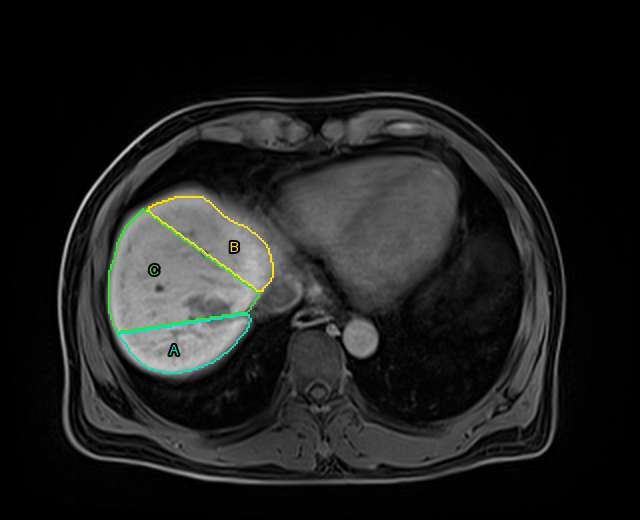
Gd-EOB-DTPA MRI, hepatobiliary phase, before liver resection, transverse slice, with lettered outlines.
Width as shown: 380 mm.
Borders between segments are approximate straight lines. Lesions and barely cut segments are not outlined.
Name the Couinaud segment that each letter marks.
A: segment 7
B: segment 4
C: segment 8